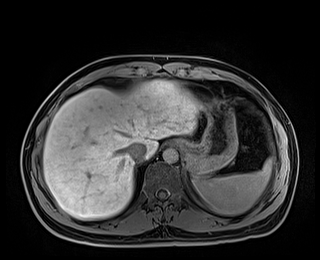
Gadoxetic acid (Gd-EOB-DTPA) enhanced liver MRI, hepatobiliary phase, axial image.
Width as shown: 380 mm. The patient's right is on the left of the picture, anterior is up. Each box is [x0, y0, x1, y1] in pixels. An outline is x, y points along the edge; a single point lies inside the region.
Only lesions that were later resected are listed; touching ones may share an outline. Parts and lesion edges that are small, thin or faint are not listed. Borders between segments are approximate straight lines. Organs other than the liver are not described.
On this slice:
- Segment I (caudate lobe): outline 142,138 148,138 153,140 156,140 158,143 156,150 148,158 145,157 146,156 146,147 145,145 138,141
- Segment II (left lateral section, superior): outline 154,80 175,82 181,88 189,92 198,102 200,108 196,115 195,126 191,132 172,134 159,139 144,137 144,126 139,96 136,88 143,83
- Segment IV (left medial section): outline 91,88 103,88 112,92 126,92 135,88 138,96 143,126 143,137 135,141 126,134 113,128 68,101 74,96
- Segment VII (right posterior section, superior): outline 126,152 133,161 132,191 128,201 123,207 110,215 99,217 79,217 71,214 59,204 46,181 44,168
- Segment VIII (right anterior section, superior): outline 66,102 72,104 113,129 126,135 134,141 125,147 125,152 44,167 44,149 48,131 55,115